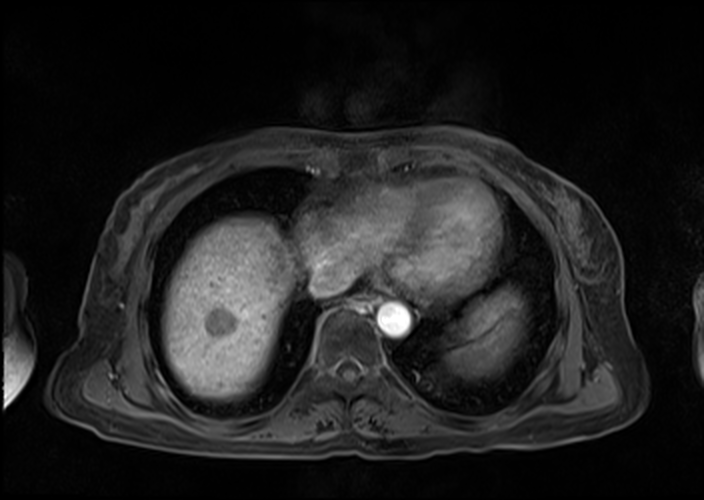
Preoperative liver MRI, hepatobiliary phase (gadoxetate), axial slice.
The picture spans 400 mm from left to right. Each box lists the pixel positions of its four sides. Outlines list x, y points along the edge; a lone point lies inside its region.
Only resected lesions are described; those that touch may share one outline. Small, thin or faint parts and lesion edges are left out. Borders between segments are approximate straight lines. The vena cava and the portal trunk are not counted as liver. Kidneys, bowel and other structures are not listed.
The liver is seen at left=168, top=226, right=291, bottom=395. The spleen occupies outline (514, 322) (519, 322) (521, 331) (513, 340) (505, 357) (501, 358) (493, 371) (486, 371) (485, 373) (466, 371) (454, 365) (448, 359) (450, 356) (465, 354) (476, 346) (487, 344) (500, 328). Lesion: left=206, top=308, right=235, bottom=335, in segment VII, 18 mm across on this slice, hypointense relative to the liver.